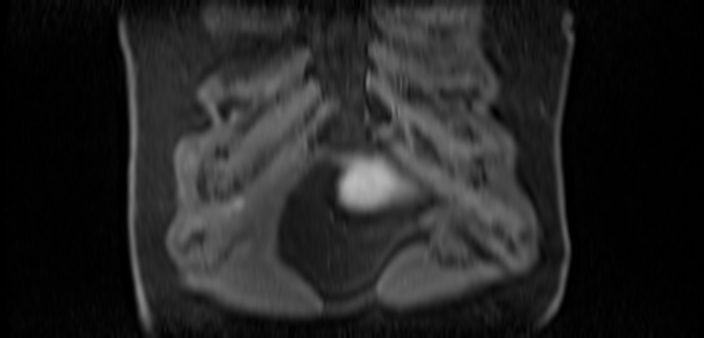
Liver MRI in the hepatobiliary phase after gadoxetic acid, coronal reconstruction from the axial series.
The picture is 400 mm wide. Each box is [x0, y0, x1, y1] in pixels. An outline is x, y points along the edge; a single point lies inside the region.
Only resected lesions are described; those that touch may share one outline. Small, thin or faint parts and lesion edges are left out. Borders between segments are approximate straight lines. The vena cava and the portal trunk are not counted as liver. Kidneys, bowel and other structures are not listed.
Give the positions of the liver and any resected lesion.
The liver occupies outline 345,153 380,153 382,158 392,158 403,183 411,186 411,199 403,200 400,205 387,205 384,210 345,210 342,202 336,199 340,194 340,180 346,178 346,170 338,167 338,159.
This slice passes through no resected lesion.